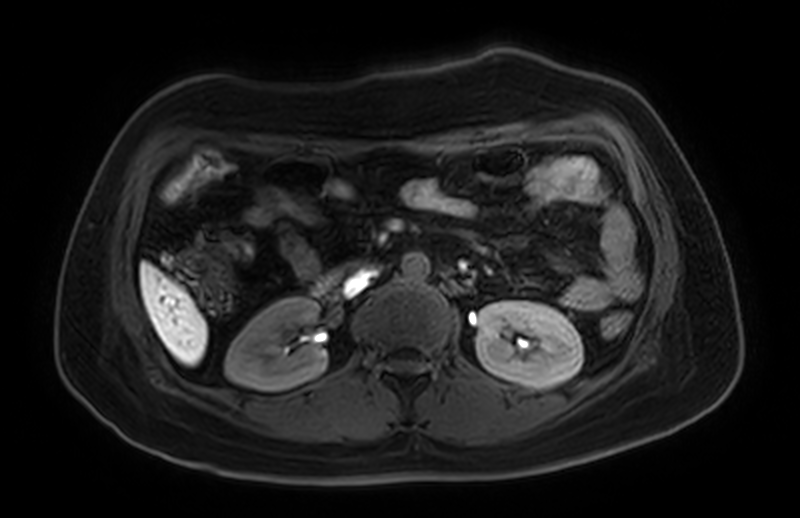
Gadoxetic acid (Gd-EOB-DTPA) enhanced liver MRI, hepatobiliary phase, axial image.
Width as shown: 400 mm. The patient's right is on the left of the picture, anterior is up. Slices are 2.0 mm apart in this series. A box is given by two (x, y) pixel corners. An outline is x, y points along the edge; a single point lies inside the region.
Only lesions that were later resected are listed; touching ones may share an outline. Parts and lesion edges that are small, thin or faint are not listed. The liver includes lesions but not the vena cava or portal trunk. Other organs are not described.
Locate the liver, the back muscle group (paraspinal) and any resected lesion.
The liver lies at (140, 264)-(207, 363). The right back muscle group (paraspinal) lies at (246, 378)-(401, 439). The left back muscle group (paraspinal) lies at (414, 380)-(567, 439).